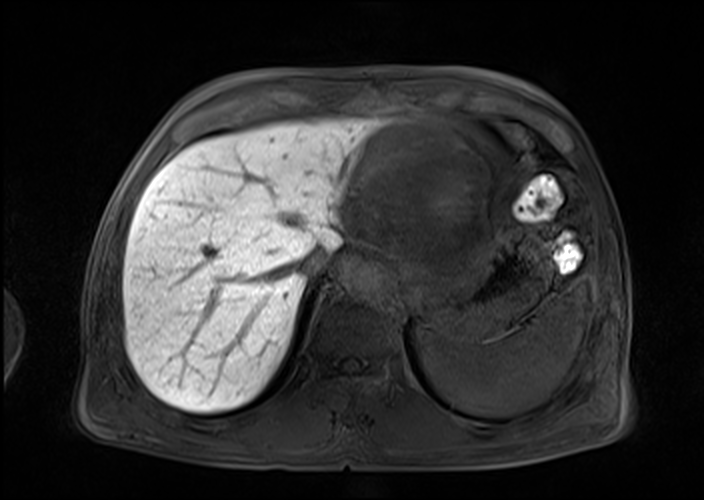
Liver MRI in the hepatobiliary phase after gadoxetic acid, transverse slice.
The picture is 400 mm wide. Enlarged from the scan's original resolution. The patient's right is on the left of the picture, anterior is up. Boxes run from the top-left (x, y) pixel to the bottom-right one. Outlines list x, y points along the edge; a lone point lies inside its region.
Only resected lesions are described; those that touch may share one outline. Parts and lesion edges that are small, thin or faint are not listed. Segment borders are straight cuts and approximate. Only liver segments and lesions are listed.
{"segment I (caudate lobe)": "outline 320,226 323,226 324,228 333,228 339,234 339,237 341,238 339,247 328,251 323,245 312,245 311,247 308,245 308,242 306,241 308,234 314,228 319,228", "segment II (left lateral section, superior)": "outline 370,112 443,120 475,136 495,154 497,173 493,201 491,207 487,206 487,231 473,253 461,263 451,267 428,267 394,261 350,241 333,225 322,221 300,118 333,118", "segment IV (left medial section)": "outline 298,118 323,222 307,234 307,249 164,163 196,142", "segment VII (right posterior section, superior)": "outline 294,268 301,272 305,285 297,296 287,343 273,373 247,401 223,411 194,413 164,403 144,387 124,347 124,306", "segment VIII (right anterior section, superior)": "outline 162,164 307,251 293,269 124,305 120,299 120,280 128,224 146,184", "liver lesion": "outline 402,116 427,116 453,124 487,144 495,154 497,173 493,201 491,207 487,206 487,231 473,253 457,265 424,265 368,249 348,235 340,219 342,184 360,138 376,124; located in segment II; 96 mm across on this slice; hypointense relative to the liver"}